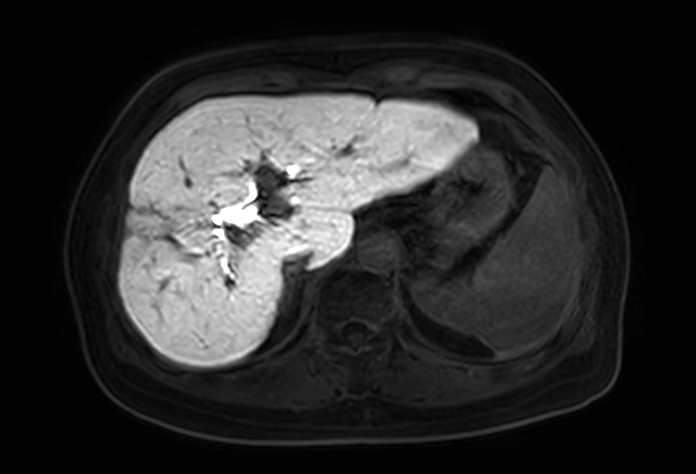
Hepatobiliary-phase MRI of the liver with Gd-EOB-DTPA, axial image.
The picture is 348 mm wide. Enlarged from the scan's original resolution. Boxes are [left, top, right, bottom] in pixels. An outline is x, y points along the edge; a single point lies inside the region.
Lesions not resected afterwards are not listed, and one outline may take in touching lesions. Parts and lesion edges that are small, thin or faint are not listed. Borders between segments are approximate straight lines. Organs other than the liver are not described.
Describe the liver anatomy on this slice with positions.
Segment I occupies outline 298,206 345,210 353,218 349,245 325,265 311,271 306,269 312,257 309,253 284,253 274,235 274,228 289,218. Segment III lies at outline 302,96 355,96 374,106 384,102 437,106 469,120 475,126 475,137 431,175 405,189 376,195 351,211 315,205 292,207 280,197 280,190 294,178 284,169 276,100. Segment IV lies at outline 218,98 277,102 285,171 274,163 273,155 244,161 241,166 241,171 251,178 251,189 245,199 259,210 259,217 140,161 164,126 196,104. Segment V is seen at outline 138,162 257,218 237,229 273,232 285,255 281,259 120,255 122,242 130,235 126,231 126,216 134,206 128,201 128,190. Segment VI is seen at outline 120,256 281,260 281,287 265,335 247,353 215,365 194,365 162,353 140,331 124,305.